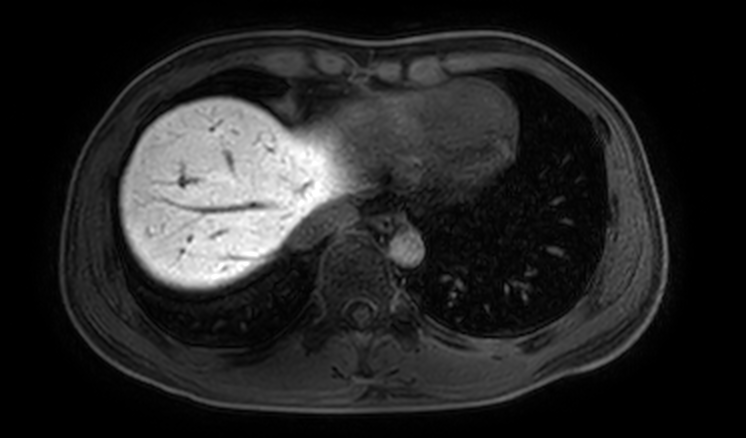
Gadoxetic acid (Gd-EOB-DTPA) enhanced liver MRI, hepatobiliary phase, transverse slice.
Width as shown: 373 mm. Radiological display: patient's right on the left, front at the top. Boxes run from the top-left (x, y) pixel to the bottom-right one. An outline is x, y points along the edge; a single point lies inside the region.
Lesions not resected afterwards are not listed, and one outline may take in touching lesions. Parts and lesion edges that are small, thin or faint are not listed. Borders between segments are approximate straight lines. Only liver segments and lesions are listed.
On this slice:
- Segment II: (324, 162)
- Segment IV: (244, 133)
- Segment VII: (207, 275)
- Segment VIII: (181, 203)
No resected lesion lies on this slice.